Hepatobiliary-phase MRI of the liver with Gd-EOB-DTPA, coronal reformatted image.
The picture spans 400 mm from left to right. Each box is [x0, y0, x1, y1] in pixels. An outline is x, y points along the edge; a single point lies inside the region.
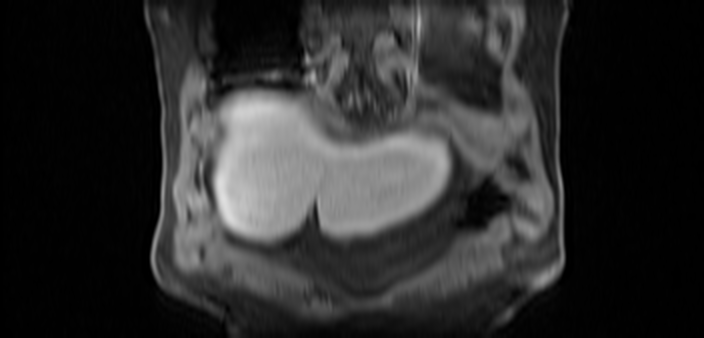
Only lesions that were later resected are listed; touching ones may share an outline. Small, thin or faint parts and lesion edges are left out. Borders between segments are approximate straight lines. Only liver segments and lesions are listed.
Segment III (left lateral section, inferior) is seen at [318, 142, 447, 242]. Segment IV (left medial section): [216, 95, 337, 247].